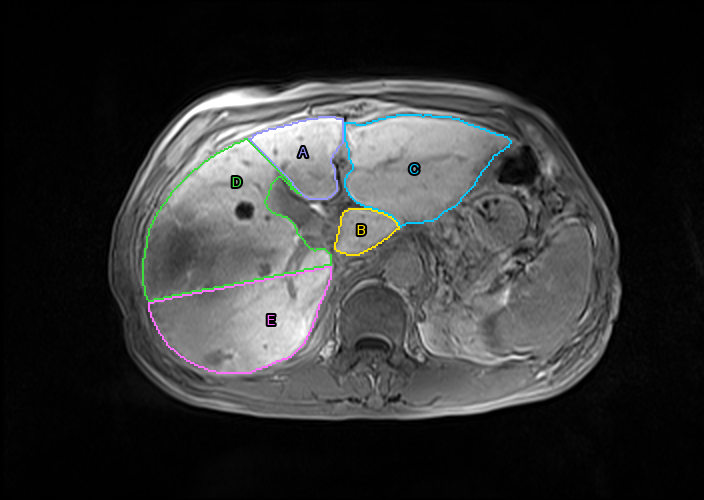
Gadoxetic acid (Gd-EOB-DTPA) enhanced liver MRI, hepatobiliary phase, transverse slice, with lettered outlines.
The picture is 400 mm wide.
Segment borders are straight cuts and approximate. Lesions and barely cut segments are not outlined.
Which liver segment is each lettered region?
A: segment IV
B: segment I
C: segment III
D: segment VIII
E: segment VII